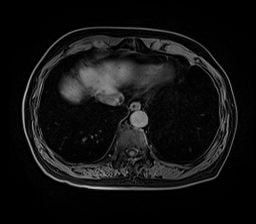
Liver MRI in the hepatobiliary phase after gadoxetic acid, axial slice.
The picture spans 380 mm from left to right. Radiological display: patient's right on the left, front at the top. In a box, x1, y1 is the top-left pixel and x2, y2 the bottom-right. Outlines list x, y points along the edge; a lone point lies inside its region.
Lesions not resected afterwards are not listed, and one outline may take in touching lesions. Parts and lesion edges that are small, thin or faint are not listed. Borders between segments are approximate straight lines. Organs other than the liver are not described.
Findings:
- Segment II: (122, 71)
- Segment IV: (104, 76)
- Segment VIII: (73, 89)
- Lesion: x1=83 y1=87 x2=95 y2=95; located in segment VIII; longest diameter 20 mm here; hypointense to the surrounding liver